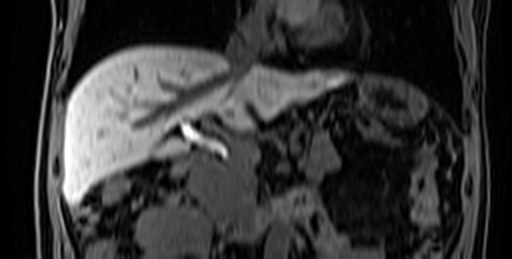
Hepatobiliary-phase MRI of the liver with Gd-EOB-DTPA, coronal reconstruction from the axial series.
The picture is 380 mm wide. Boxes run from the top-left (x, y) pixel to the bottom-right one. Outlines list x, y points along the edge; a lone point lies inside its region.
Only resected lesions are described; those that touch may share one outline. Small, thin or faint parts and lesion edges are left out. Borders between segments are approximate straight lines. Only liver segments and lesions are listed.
Segment I (caudate lobe): outline 233,93 242,93 247,98 257,118 257,128 232,128 216,112 218,106. Segment II (left lateral section, superior): outline 258,65 261,69 275,69 277,73 288,73 291,77 302,77 305,73 349,75 334,88 325,88 306,100 289,100 283,108 278,109 253,109 242,92 234,92 234,77 242,77. Segment III (left lateral section, inferior) is seen at outline 255,109 276,109 277,112 275,116 269,116 267,120 258,120 254,112. Segment IV (left medial section) occupies outline 204,53 215,53 217,57 223,57 227,61 225,75 233,77 233,92 211,112 200,112 198,108 198,98 208,83 210,67. Segment V (right anterior section, inferior) occupies outline 66,121 176,121 177,124 165,130 144,161 129,165 126,169 117,169 106,177 99,177 87,187 75,205 70,205 64,193. Segment VIII (right anterior section, superior) is seen at outline 134,45 181,45 183,49 203,49 209,67 207,83 197,98 199,116 189,116 187,120 178,121 66,120 68,102 76,86 90,69 106,57 112,57 120,49 132,49.
This slice passes through no resected lesion.